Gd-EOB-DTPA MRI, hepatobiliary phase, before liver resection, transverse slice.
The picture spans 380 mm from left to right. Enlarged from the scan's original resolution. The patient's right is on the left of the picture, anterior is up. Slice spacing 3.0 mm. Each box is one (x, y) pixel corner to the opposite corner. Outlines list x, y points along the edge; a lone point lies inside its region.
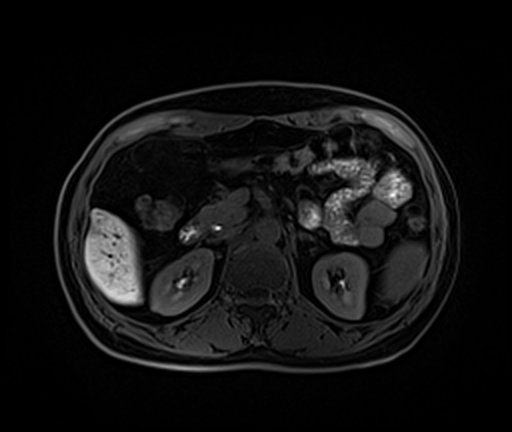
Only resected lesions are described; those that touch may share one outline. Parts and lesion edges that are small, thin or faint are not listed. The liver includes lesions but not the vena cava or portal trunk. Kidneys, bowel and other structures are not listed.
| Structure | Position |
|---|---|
| liver | outline 94,210 103,210 119,218 133,238 139,282 139,301 135,303 120,303 108,297 90,275 86,263 86,238 92,229 |
| spleen | outline 410,242 415,242 423,248 423,263 419,268 417,279 403,295 388,297 386,274 390,262 394,257 394,252 400,246 |
| right paraspinal musculature | outline 218,310 227,310 232,316 253,322 251,337 247,338 243,347 216,347 209,351 198,351 168,343 158,337 164,330 171,330 172,336 179,336 202,316 209,316 |
| left paraspinal musculature | outline 294,314 307,314 317,318 336,336 339,336 340,332 359,332 361,337 351,345 327,351 314,351 309,347 276,347 272,343 274,338 268,333 268,324 281,318 281,327 285,330 |